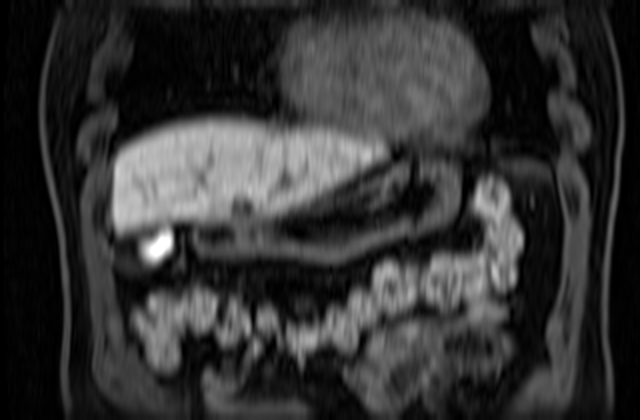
Liver MRI in the hepatobiliary phase after gadoxetic acid, coronal reformatted image.
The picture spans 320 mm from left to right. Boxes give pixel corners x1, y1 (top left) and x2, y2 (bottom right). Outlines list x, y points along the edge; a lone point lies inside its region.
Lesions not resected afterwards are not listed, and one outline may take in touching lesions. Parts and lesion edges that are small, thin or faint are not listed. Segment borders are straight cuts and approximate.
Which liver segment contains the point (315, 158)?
Segment II.
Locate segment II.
Outline 299,126 336,126 339,133 378,133 385,148 383,159 373,160 370,167 359,167 346,181 325,188 322,195 254,195 254,190 260,189 274,173 284,134 296,133.
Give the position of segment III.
x1=250 y1=195 x2=309 y2=216.
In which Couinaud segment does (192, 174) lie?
Segment IV.
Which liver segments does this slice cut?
Segments II, III and IV.